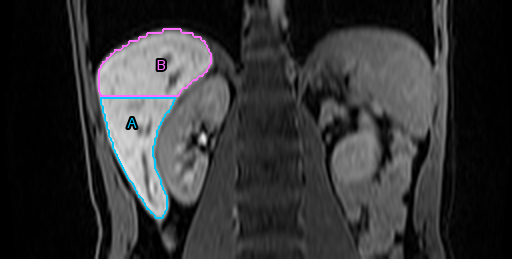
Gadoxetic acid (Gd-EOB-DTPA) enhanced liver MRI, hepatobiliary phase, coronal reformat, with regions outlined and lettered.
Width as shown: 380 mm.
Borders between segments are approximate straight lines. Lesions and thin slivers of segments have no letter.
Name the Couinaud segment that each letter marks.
A: segment 6
B: segment 7